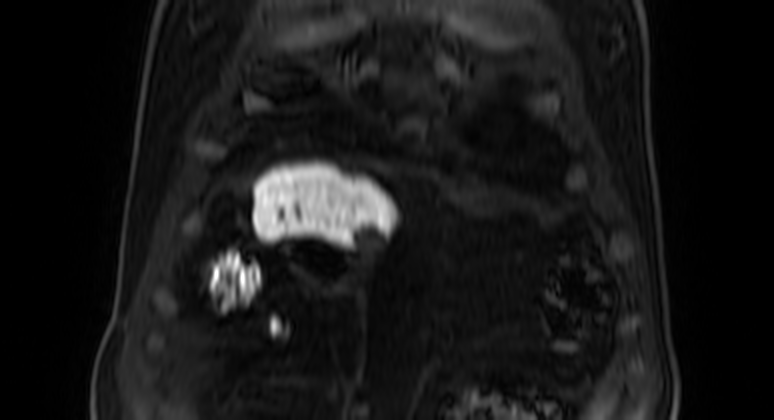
Gd-EOB-DTPA MRI, hepatobiliary phase, before liver resection, coronal reformat.
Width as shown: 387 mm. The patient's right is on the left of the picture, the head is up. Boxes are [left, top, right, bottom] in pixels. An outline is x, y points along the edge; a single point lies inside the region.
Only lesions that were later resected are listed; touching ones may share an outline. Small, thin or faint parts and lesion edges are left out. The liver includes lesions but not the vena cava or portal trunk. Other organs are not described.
{"liver": "[250, 160, 397, 247]"}
No lesion that was later resected is cut by this slice.